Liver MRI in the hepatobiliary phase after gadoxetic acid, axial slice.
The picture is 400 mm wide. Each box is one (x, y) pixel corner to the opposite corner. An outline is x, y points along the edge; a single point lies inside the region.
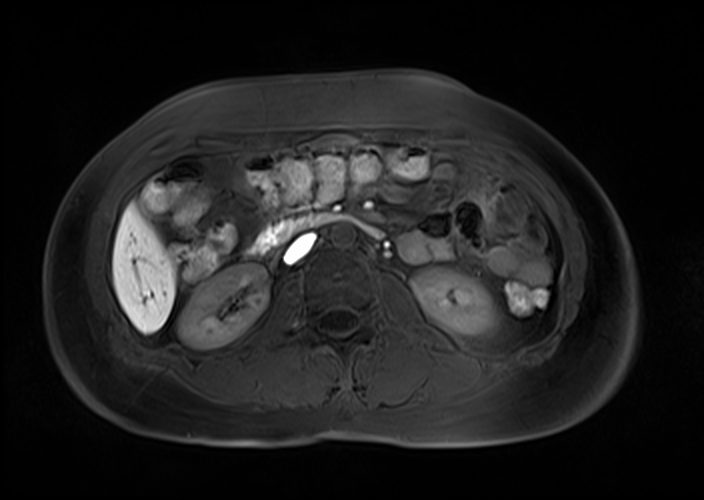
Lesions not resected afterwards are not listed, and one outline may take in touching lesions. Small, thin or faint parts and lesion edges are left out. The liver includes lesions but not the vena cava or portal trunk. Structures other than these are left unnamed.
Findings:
- Liver: (112, 204) to (173, 331)
- Right paraspinal muscle group (erector spinae): (198, 348) to (339, 403)
- Left paraspinal muscle group (erector spinae): (393, 373)
No resected lesion lies on this slice.